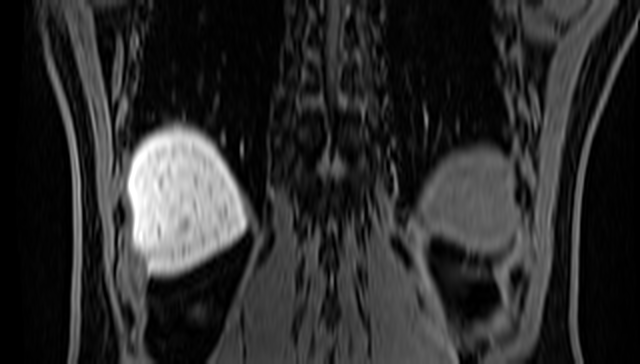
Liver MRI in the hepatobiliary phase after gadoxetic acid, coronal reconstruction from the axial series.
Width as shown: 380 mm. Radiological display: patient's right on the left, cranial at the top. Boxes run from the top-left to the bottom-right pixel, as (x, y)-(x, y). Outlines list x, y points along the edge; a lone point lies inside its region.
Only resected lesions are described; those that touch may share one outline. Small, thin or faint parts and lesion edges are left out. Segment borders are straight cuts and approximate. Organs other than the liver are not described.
On this slice:
- Segment VI: outline (135, 207) (242, 207) (245, 226) (228, 247) (211, 252) (202, 262) (195, 262) (184, 272) (149, 272) (148, 259) (134, 241)
- Segment VII: outline (169, 126) (198, 131) (201, 137) (211, 142) (235, 183) (241, 206) (133, 207) (128, 183) (136, 153) (148, 137) (154, 137) (157, 131) (167, 131)